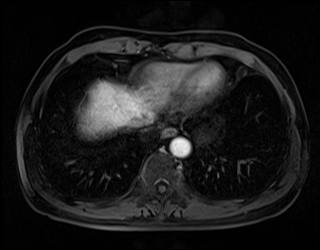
Gd-EOB-DTPA MRI, hepatobiliary phase, before liver resection: 8 axial images, cranial to caudal.
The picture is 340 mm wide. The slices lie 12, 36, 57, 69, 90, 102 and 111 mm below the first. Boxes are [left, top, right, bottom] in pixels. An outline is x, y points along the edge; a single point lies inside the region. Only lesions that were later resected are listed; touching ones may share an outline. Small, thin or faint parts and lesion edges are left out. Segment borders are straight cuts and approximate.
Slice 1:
Cuts segments II, IV and VIII.
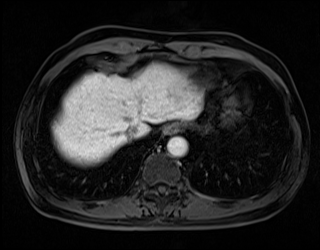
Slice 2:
Cuts segments I, II, IV, VII and VIII.
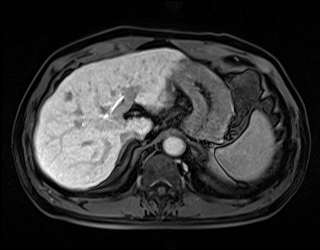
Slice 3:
Cuts segments I, II, IV, VII and VIII. Liver lesion at [64, 91, 73, 102], in segment VIII, longest diameter 14 mm here, hypointense to the surrounding liver.
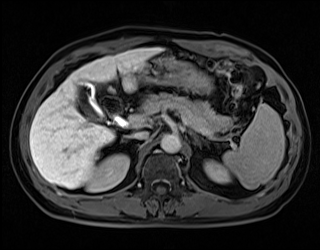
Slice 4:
Cuts segments III, IV, V and VI.
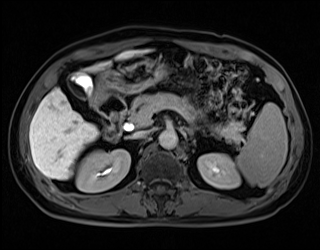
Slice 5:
Cuts segments III, V and VI.
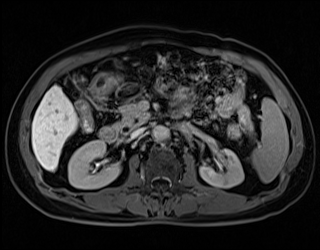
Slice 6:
Cuts segments V and VI.
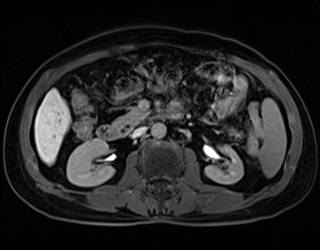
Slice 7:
Cuts the liver.
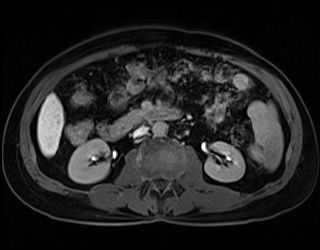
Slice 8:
Cuts the liver.
Impression: liver lesion in segment VIII, up to 14 mm across; later resected. Pathology result on record: hepatocellular carcinoma. Pathology of the surrounding liver: fibrosis or cirrhosis.